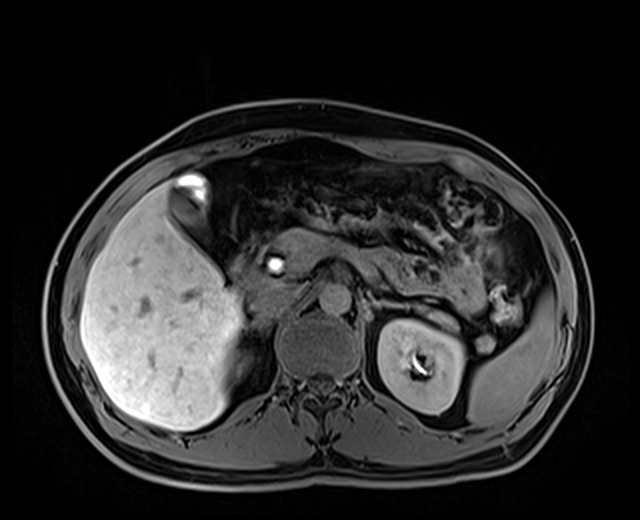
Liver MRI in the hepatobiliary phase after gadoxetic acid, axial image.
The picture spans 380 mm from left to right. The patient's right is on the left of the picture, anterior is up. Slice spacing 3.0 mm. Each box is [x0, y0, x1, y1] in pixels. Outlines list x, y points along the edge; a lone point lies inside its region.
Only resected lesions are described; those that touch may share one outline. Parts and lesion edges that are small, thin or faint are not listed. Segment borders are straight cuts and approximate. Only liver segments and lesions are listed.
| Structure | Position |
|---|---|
| Couinaud segment IV | outline 160,186 165,186 167,188 167,191 165,192 165,195 167,196 167,205 165,206 165,211 144,197 148,192 151,192 154,188 159,188 |
| Couinaud segment V | outline 142,198 161,208 173,229 217,270 223,287 235,296 237,309 82,333 80,322 90,270 118,222 |
| Couinaud segment VI | outline 232,310 239,310 239,327 223,360 223,409 211,421 195,429 170,429 124,411 104,389 82,341 82,334 86,332 |
No lesion that was later resected is cut by this slice.